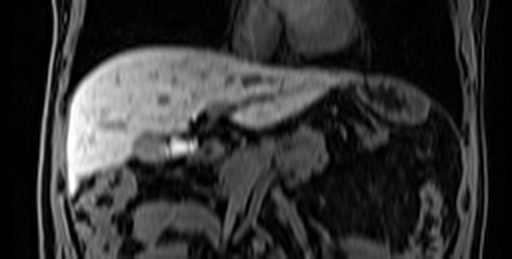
Liver MRI in the hepatobiliary phase after gadoxetic acid, coronal reconstruction from the axial series.
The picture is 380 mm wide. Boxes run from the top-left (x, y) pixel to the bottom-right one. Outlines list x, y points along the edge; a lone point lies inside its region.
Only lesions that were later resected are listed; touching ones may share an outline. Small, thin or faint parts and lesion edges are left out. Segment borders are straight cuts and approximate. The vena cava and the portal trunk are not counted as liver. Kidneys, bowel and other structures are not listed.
{"liver": "outline 152,45 209,49 245,65 267,65 269,69 352,73 353,79 333,84 303,108 271,124 238,124 232,104 213,104 197,112 180,133 142,133 120,165 83,173 72,189 68,130 78,86 110,57"}
No resected lesion lies on this slice.